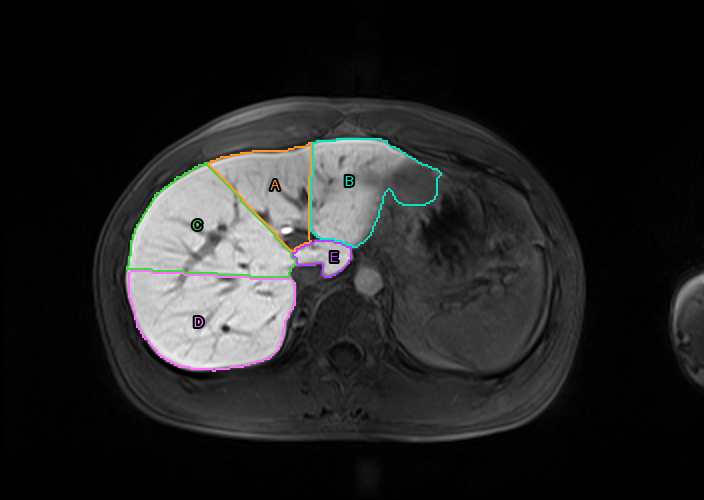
Hepatobiliary-phase MRI of the liver with Gd-EOB-DTPA, transverse slice, with regions outlined and lettered.
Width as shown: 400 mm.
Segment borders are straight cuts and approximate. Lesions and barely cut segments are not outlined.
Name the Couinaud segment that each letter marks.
A: segment IV (left medial section)
B: segment III (left lateral section, inferior)
C: segment VIII (right anterior section, superior)
D: segment VII (right posterior section, superior)
E: segment I (caudate lobe)